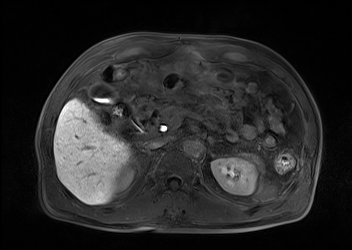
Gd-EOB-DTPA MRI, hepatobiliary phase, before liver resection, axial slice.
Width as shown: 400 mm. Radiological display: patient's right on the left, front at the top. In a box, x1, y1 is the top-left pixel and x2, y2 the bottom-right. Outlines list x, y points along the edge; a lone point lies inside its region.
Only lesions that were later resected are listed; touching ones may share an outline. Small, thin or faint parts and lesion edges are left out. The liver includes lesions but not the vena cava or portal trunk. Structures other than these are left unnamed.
The liver is seen at x1=54 y1=100 x2=128 y2=204. The right paraspinal muscle group (erector spinae) is seen at (143, 207). The left paraspinal muscle group (erector spinae) lies at (203, 209).
This slice passes through no resected lesion.